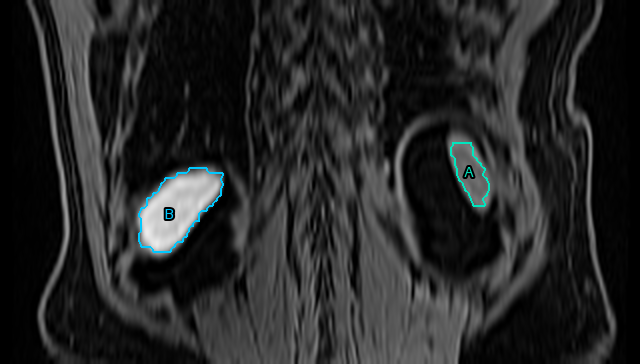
Liver MRI in the hepatobiliary phase after gadoxetic acid, coronal reformatted image, with lettered outlines.
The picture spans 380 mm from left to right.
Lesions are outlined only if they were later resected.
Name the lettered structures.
A: spleen
B: liver